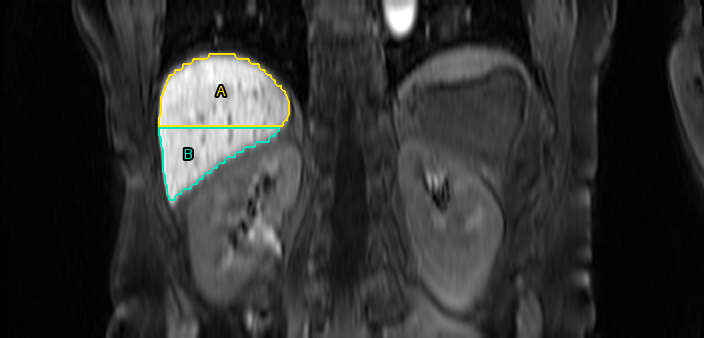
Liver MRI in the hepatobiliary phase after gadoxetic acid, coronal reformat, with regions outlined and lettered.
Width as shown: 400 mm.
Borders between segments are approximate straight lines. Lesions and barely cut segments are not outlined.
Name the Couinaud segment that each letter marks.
A: S7
B: S6